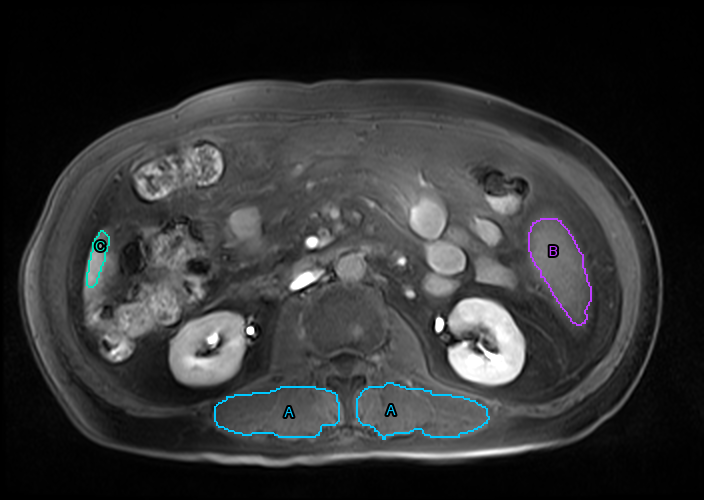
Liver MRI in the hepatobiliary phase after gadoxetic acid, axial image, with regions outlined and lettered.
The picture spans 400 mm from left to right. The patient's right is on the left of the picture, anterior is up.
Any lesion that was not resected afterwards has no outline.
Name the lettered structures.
A: paraspinal musculature
B: spleen
C: liver